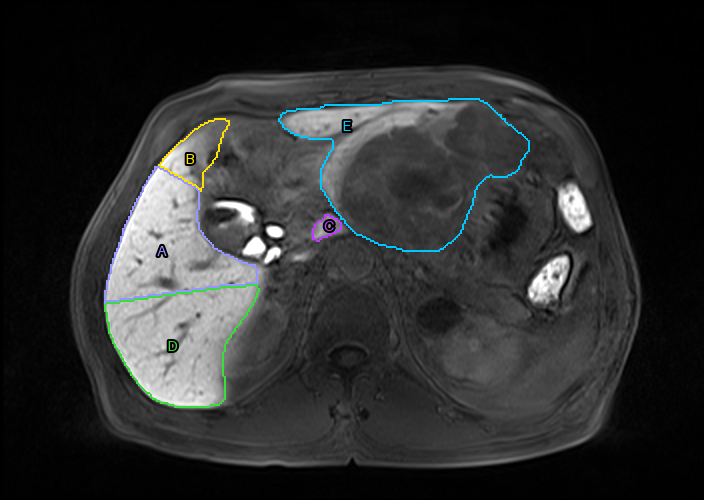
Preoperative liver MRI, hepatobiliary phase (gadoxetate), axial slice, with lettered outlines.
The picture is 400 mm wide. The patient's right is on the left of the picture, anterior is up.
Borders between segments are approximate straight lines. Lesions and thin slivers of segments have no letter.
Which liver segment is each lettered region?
A: Couinaud segment V
B: Couinaud segment IV
C: Couinaud segment I
D: Couinaud segment VI
E: Couinaud segment III